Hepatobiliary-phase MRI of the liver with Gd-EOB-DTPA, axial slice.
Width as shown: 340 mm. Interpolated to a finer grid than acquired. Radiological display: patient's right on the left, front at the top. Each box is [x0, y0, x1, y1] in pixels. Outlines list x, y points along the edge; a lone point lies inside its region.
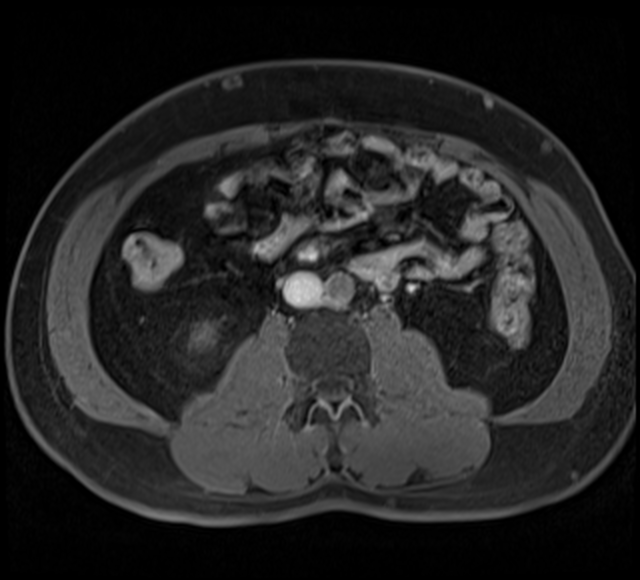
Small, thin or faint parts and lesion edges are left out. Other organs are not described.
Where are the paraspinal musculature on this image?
The right paraspinal musculature is seen at outline 268,418 279,418 294,438 306,430 321,432 325,463 301,489 264,491 259,485 248,483 241,495 216,491 196,481 176,461 176,438 198,422 251,430. Left paraspinal musculature: outline 386,414 416,418 471,416 485,424 489,447 477,461 453,475 434,475 418,465 399,483 362,483 360,474 346,461 344,434 354,424 377,426.